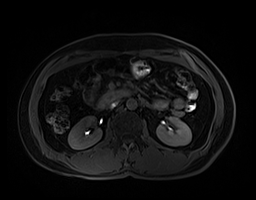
Hepatobiliary-phase MRI of the liver with Gd-EOB-DTPA, transverse slice.
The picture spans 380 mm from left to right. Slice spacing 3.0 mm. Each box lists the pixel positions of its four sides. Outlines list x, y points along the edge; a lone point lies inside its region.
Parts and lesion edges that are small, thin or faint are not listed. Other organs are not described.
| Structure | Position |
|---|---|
| right paraspinal musculature | left=70, top=149, right=126, bottom=172 |
| left paraspinal musculature | left=132, top=147, right=186, bottom=172 |